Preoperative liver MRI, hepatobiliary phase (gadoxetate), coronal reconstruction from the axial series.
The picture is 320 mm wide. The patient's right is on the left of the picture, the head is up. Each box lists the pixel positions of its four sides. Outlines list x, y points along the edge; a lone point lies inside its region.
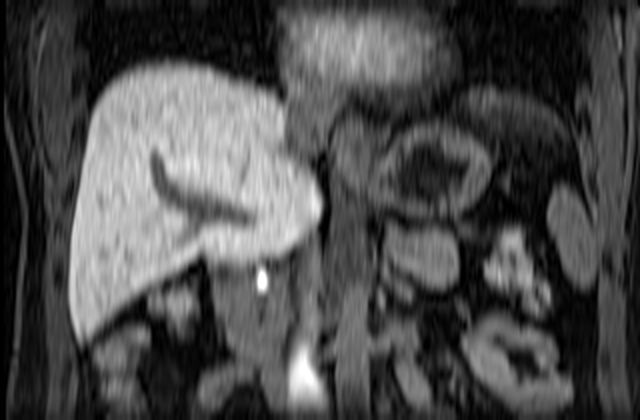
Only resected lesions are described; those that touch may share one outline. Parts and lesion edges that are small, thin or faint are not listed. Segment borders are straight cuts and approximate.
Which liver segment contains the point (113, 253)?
Couinaud segment V.
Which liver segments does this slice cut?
Couinaud segments I, IV, V and VIII.
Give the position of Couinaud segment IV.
Outline (281, 133) (281, 138) (287, 141) (291, 155) (291, 173) (281, 176) (281, 180) (273, 190) (270, 202) (259, 202) (258, 190) (262, 180) (264, 162) (272, 159).
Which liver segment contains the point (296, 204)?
Couinaud segment I.